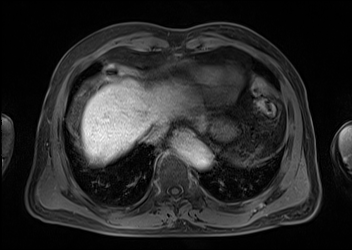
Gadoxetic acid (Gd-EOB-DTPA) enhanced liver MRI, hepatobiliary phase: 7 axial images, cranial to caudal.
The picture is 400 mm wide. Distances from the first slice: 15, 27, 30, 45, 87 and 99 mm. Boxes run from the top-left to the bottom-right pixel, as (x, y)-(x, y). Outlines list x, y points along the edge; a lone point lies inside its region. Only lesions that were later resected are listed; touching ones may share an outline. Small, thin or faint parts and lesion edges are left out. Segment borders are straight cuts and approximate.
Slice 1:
Cuts segments II, IV, VII and VIII.
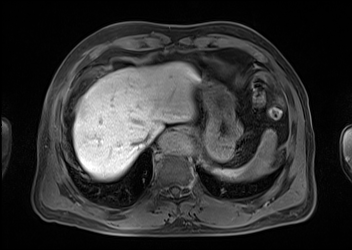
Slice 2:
Cuts segments I, II, IV, VII and VIII.
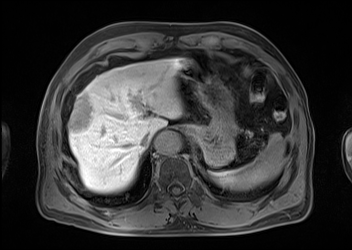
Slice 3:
Cuts segments I, III, IV, VII and VIII. Hepatic lesion at (68, 92)-(92, 133), in segment VIII, extending into segment IV, measuring 50 mm on this slice, hypointense to the surrounding liver.
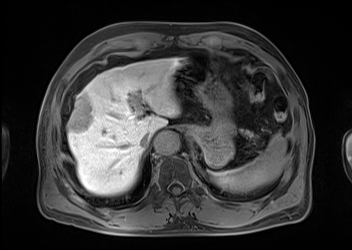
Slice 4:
Cuts segments I, III, IV, VII and VIII. Hepatic lesion at (67, 91)-(93, 133), located in segment VIII, extending into segment IV, longest diameter 52 mm here, hypointense relative to the liver.
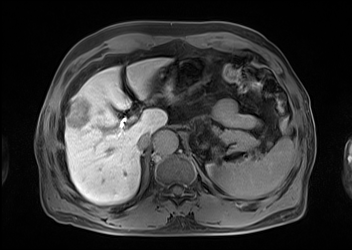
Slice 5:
Cuts segments I, III, IV, V and VI. Hepatic lesion at (66, 96)-(91, 129), located in segment V, longest diameter 39 mm here, darker than the surrounding parenchyma.
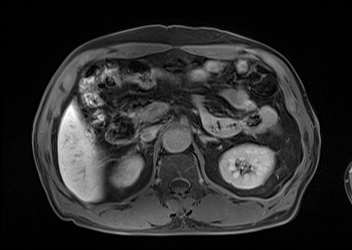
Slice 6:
Cuts segments V and VI.
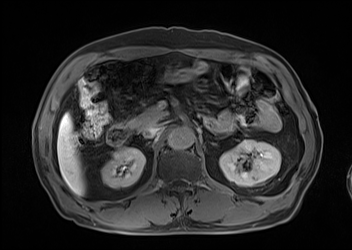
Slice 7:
Cuts the liver.
Impression: hepatic lesion in segments IV, V and VIII, up to 52 mm across; later resected. Pathology result on record: hepatocellular carcinoma. Non-tumoral liver on pathology: fibrosis or cirrhosis.